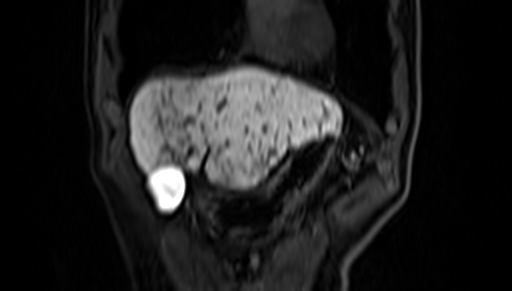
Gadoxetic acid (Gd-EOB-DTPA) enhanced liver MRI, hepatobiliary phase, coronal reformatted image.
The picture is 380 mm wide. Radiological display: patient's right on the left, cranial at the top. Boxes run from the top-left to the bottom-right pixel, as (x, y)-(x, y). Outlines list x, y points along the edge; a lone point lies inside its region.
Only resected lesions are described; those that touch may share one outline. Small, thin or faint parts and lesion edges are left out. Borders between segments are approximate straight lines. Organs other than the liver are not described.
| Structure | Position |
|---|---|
| S2 | outline (244, 65) (253, 65) (255, 69) (267, 69) (269, 73) (279, 73) (281, 77) (291, 77) (293, 81) (300, 81) (311, 89) (318, 89) (339, 106) (339, 116) (218, 116) (226, 99) (230, 69) (242, 69) |
| S3 | outline (217, 117) (340, 117) (341, 120) (335, 132) (319, 132) (303, 144) (289, 144) (285, 152) (252, 185) (223, 185) (220, 181) (211, 181) (206, 172) (210, 152) (210, 146) (206, 144) (206, 134) |
| S4 | outline (218, 73) (229, 73) (227, 91) (213, 124) (205, 134) (199, 164) (194, 169) (189, 161) (154, 161) (152, 165) (145, 165) (142, 160) (142, 146) (130, 120) (132, 106) (140, 90) (149, 81) (164, 81) (166, 77) (216, 77) |
| S5 | outline (132, 129) (141, 146) (141, 160) (143, 162) (142, 165) (140, 164) (136, 156) (136, 150) (132, 144) |